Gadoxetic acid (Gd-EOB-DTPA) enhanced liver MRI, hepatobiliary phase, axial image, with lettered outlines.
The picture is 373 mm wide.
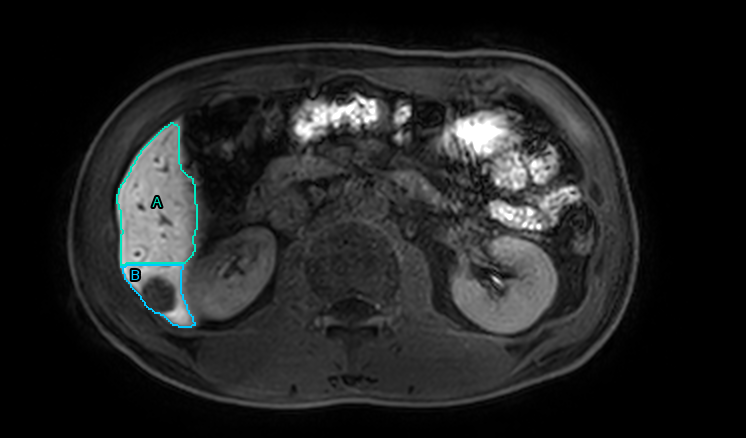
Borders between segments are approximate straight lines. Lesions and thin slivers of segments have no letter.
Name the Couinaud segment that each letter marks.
A: segment V
B: segment VI